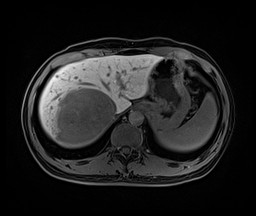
Gd-EOB-DTPA MRI, hepatobiliary phase, before liver resection, transverse slice.
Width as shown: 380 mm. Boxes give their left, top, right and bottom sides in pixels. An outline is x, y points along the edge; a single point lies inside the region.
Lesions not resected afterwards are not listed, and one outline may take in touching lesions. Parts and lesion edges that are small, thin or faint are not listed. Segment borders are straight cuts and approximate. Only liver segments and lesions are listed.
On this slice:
- Segment I: outline (114, 95) (119, 95) (129, 100) (129, 106) (120, 112) (117, 112) (116, 105) (112, 99) (112, 96)
- Segment II: outline (143, 54) (150, 54) (161, 57) (161, 58) (152, 66) (148, 74) (147, 87) (144, 94) (136, 98) (128, 99) (123, 96) (119, 56) (133, 56)
- Segment IV: outline (113, 55) (118, 55) (122, 95) (110, 95) (90, 58)
- Segment VII: outline (41, 100) (112, 105) (115, 106) (116, 112) (112, 120) (102, 132) (93, 140) (78, 146) (65, 146) (57, 142) (45, 130) (42, 125) (39, 112) (39, 106)
- Segment VIII: outline (86, 59) (90, 59) (115, 105) (41, 99) (44, 89) (58, 70) (68, 64) (79, 62)
- Liver lesion: outline (78, 89) (89, 89) (104, 93) (113, 103) (114, 115) (107, 126) (94, 139) (83, 143) (66, 143) (57, 139) (56, 137) (55, 117) (58, 109) (60, 107) (61, 101) (66, 94) (70, 91); located in segment VII, extending into segment VIII; 100 mm across on this slice; hypointense relative to the liver